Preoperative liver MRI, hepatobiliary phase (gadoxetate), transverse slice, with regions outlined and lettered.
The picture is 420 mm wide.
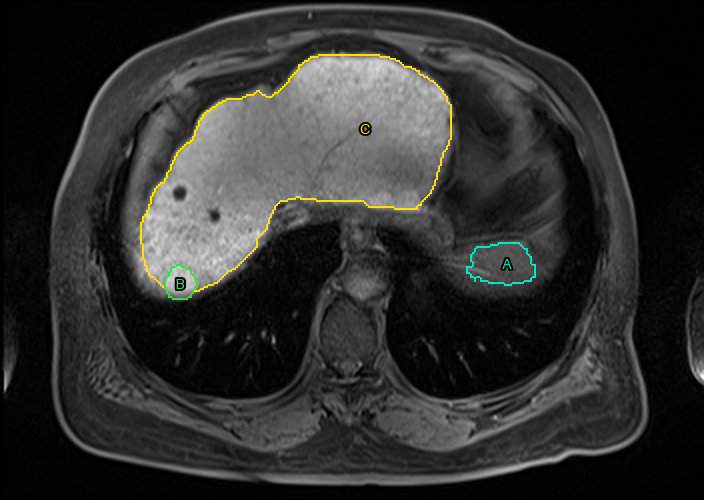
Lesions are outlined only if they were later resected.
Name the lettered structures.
A: spleen
B: lesion (later resected)
C: liver